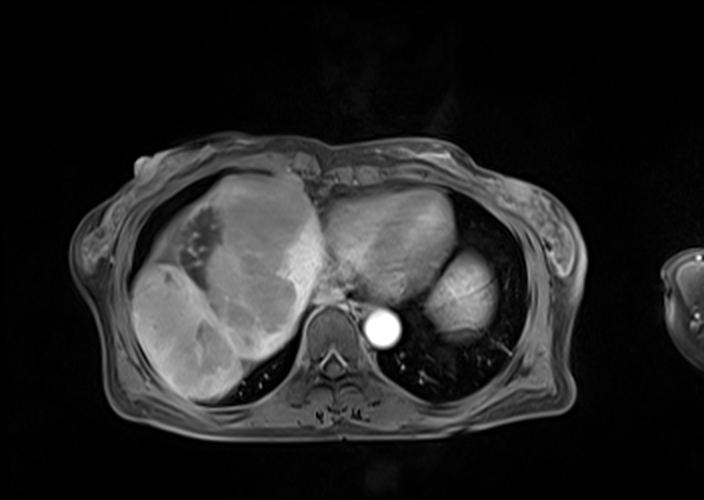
Liver MRI in the hepatobiliary phase after gadoxetic acid, axial slice.
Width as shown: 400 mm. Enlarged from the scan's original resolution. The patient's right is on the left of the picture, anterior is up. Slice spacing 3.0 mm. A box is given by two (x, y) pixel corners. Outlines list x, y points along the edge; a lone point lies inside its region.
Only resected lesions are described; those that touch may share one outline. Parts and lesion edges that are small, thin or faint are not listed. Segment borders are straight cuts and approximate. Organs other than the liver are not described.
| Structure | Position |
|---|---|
| S7 | outline (148, 262) (301, 312) (297, 331) (275, 355) (256, 363) (225, 395) (217, 399) (182, 397) (150, 365) (136, 337) (132, 319) (134, 288) |
| S8 | outline (232, 176) (277, 176) (299, 186) (311, 200) (323, 232) (323, 265) (317, 272) (317, 285) (311, 288) (311, 297) (303, 311) (294, 311) (150, 263) (156, 244) (168, 228) (220, 180) |
| focal liver lesion | outline (236, 176) (273, 178) (297, 186) (313, 206) (313, 229) (297, 254) (303, 307) (281, 339) (243, 364) (241, 377) (225, 393) (196, 399) (180, 393) (156, 365) (136, 327) (134, 296) (148, 264) (160, 253) (166, 232) (220, 180); in S7 and S8; 135 mm across on this slice |